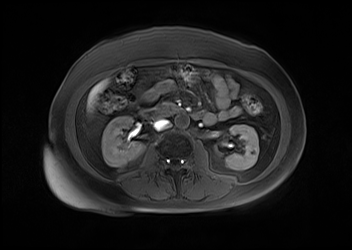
Gadoxetic acid (Gd-EOB-DTPA) enhanced liver MRI, hepatobiliary phase, axial image.
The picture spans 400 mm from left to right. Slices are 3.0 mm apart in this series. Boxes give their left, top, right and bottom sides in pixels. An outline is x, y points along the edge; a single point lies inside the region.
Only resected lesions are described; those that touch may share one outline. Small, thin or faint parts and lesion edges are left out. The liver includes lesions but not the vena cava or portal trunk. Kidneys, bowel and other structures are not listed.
Findings:
- Liver: outline (105, 79) (107, 80) (107, 83) (106, 84) (106, 85) (105, 85) (104, 87) (102, 88) (94, 96) (94, 97) (93, 98) (93, 101) (92, 102) (91, 105) (89, 107) (88, 107) (88, 97) (89, 96) (89, 94) (90, 93) (92, 88) (95, 85) (96, 85) (98, 83) (101, 82)
- Right paraspinal muscle group (erector spinae): (141, 187)
- Left paraspinal muscle group (erector spinae): (212, 189)
This slice passes through no resected lesion.